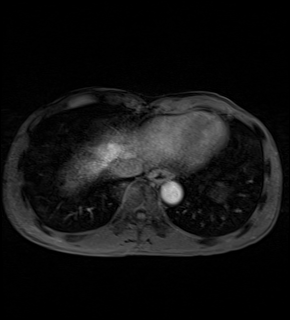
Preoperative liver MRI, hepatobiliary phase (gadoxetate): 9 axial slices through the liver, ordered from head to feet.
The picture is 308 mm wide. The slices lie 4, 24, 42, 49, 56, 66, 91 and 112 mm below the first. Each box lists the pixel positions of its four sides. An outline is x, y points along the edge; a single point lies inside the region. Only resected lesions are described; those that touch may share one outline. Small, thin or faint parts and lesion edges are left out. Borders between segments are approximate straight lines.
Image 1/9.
Cuts segments IV and VIII.
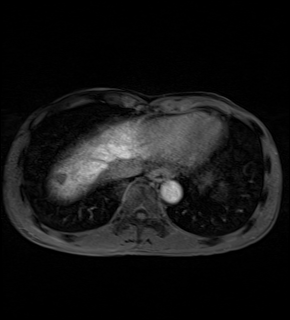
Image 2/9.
Cuts segments II, IV and VIII. Liver lesion 1 at left=53, top=172, right=66, bottom=184, located in segment VIII, 16 mm across on this slice, hypointense relative to the liver.
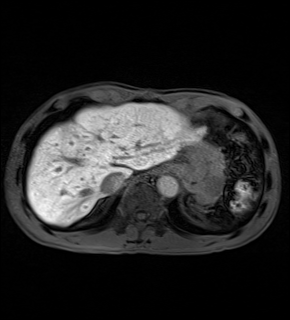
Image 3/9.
Cuts segments I, II, IV, VII and VIII.
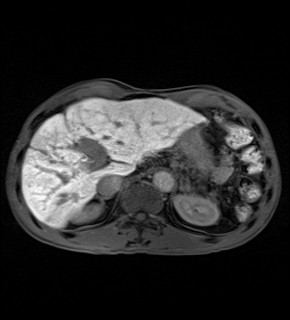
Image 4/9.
Cuts segments I, II, IV, VII and VIII. Liver lesion 2 at left=125, top=163, right=133, bottom=170, located in segment I, 11 mm across on this slice.
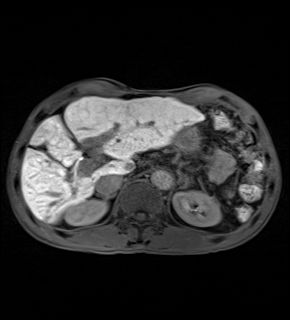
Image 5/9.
Cuts segments I, III, IV, VII and VIII. Liver lesion 2 at left=122, top=161, right=135, bottom=170, in segment I, longest diameter 15 mm here, hypointense to the surrounding liver.
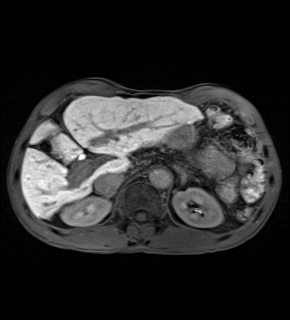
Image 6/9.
Cuts segments I, III, IV, V and VI.
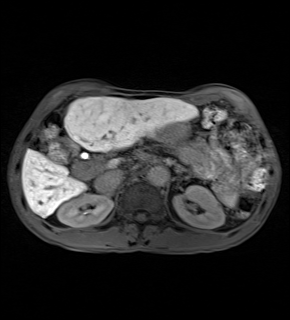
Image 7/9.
Cuts segments III, V and VI.
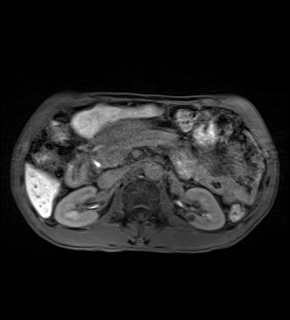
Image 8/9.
Cuts segments III, V and VI.
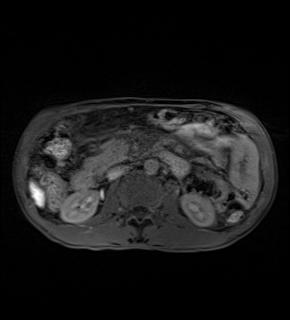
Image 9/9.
Cuts segment VI.
Summary: liver lesion 1 in segment VIII, up to 16 mm across; liver lesion 2 in segment I, up to 15 mm across; later resected.